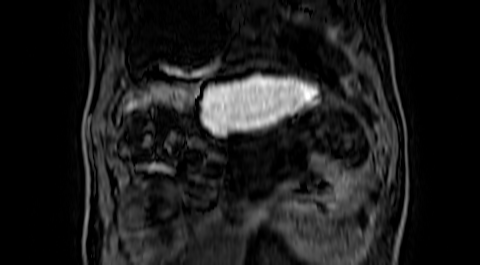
Gadoxetic acid (Gd-EOB-DTPA) enhanced liver MRI, hepatobiliary phase, coronal reconstruction from the axial series.
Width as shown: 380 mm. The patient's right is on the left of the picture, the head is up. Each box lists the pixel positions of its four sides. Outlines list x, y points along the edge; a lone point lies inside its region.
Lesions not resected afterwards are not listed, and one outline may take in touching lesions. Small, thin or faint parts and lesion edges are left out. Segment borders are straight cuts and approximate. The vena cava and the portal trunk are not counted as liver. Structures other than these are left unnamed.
The liver is seen at left=201, top=76, right=313, bottom=135.
This slice passes through no resected lesion.